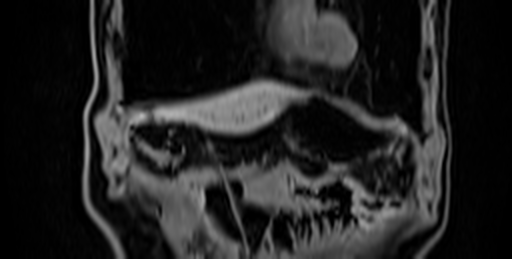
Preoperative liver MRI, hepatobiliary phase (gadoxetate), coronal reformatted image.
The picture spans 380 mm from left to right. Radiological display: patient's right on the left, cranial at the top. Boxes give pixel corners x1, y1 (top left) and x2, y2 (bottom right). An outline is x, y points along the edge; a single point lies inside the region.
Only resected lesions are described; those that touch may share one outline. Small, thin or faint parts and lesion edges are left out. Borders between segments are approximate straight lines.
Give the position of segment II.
Outline 251,81 276,81 279,85 290,85 293,89 306,89 309,95 304,100 291,100 280,109 186,108 189,101 216,97 229,89 240,89.
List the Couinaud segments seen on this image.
Segments II, III and IV.
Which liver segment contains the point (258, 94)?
Segment II.